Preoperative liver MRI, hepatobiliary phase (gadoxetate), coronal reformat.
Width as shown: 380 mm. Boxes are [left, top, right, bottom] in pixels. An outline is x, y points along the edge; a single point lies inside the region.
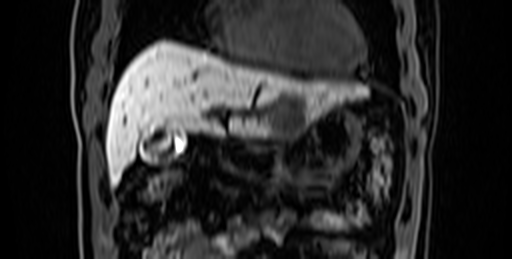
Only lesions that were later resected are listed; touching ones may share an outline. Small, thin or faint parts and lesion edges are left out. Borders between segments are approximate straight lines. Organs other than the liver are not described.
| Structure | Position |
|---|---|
| S2 | outline 224,57 227,57 229,65 243,65 245,69 281,69 285,77 294,77 297,81 350,81 353,85 362,85 371,91 368,96 351,96 341,104 333,104 330,109 224,108 |
| S3 | outline 271,109 328,109 329,112 317,116 311,122 311,128 305,128 296,141 277,141 275,137 266,137 263,141 261,137 243,137 241,133 230,132 228,122 231,117 267,117 |
| S4 | outline 165,36 223,57 223,108 211,108 207,116 221,122 219,128 227,130 224,137 195,133 180,124 154,124 152,61 156,41 |
| S5 | outline 108,146 135,146 137,150 133,160 123,167 119,175 117,189 112,189 110,180 112,167 |
| S8 | outline 148,45 153,45 153,124 147,124 141,130 136,145 107,145 104,138 112,98 116,95 122,74 130,61 134,61 138,53 142,53 |
| focal liver lesion | outline 283,89 288,89 291,93 302,93 307,102 307,108 303,110 307,124 296,141 277,141 275,137 270,136 272,110 264,106 273,105; in S3 with extension into S2; measuring 40 mm on this slice; darker than the surrounding parenchyma |